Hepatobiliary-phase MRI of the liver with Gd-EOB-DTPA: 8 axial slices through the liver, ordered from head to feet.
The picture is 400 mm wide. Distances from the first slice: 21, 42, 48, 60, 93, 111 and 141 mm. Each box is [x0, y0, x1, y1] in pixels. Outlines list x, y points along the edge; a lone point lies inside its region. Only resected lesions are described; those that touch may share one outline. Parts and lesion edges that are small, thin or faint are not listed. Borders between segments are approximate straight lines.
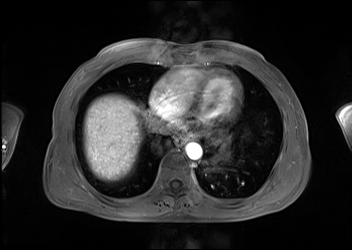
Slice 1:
Shows segments IV, VII and VIII.
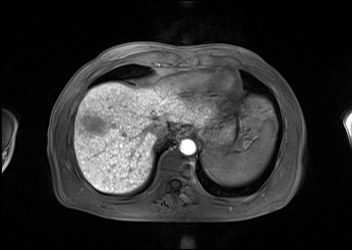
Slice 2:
Shows segments II, IV, VII and VIII. Hepatic lesion at [78, 109, 109, 135], in segment VIII, 38 mm across on this slice, hypointense relative to the liver.
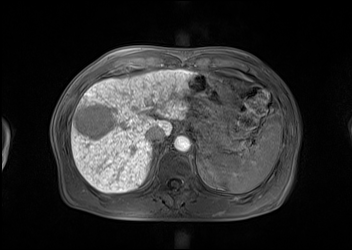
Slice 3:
Shows segments I, II, IV, VII and VIII. Hepatic lesion at [73, 103, 115, 140], located in segment VIII, measuring 49 mm on this slice, hypointense relative to the liver.
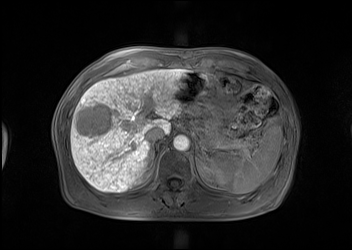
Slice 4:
Shows segments I, II, IV, VII and VIII. Hepatic lesion at [76, 103, 111, 138], lying in segment VIII, measuring 46 mm on this slice, hypointense relative to the liver.
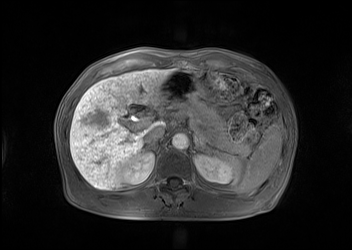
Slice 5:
Shows segments I, III, IV, V and VI. Hepatic lesion at [79, 109, 108, 128], located in segment V, measuring 36 mm on this slice, hypointense to the surrounding liver.
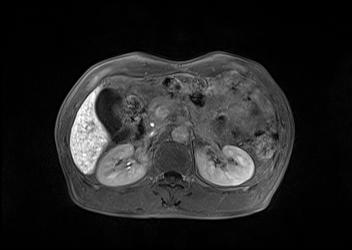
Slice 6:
Shows the liver.
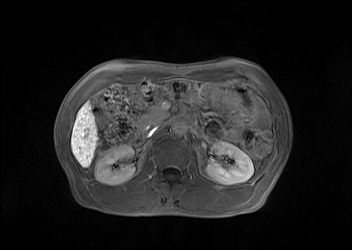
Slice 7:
Shows the liver.
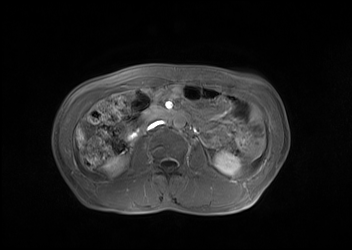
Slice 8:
Shows the liver.
Overall: hepatic lesion in segment VIII, extending into segment V, up to 49 mm across; later resected. Histology of the resected specimen: hepatocellular carcinoma. Non-tumoral liver on pathology: fibrosis or cirrhosis.